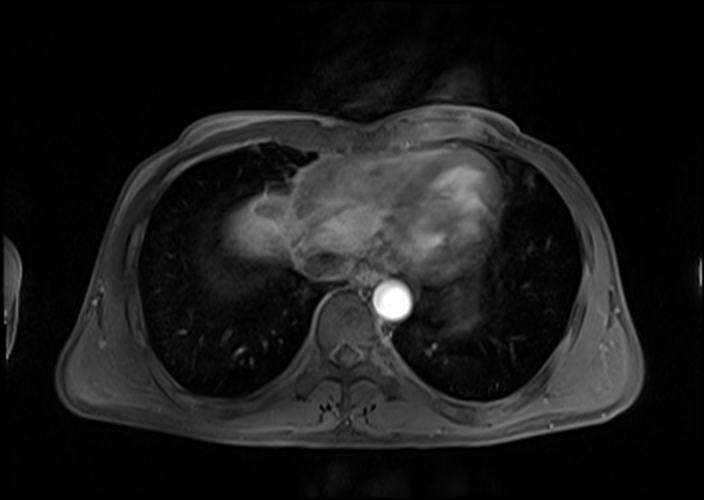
Gd-EOB-DTPA MRI, hepatobiliary phase, before liver resection, transverse slice.
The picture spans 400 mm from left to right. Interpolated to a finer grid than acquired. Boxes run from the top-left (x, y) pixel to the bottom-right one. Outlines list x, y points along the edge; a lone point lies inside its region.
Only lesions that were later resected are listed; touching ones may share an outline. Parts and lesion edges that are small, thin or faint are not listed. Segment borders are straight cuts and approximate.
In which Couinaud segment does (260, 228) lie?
Segment VIII.
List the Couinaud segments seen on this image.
Segment VIII.